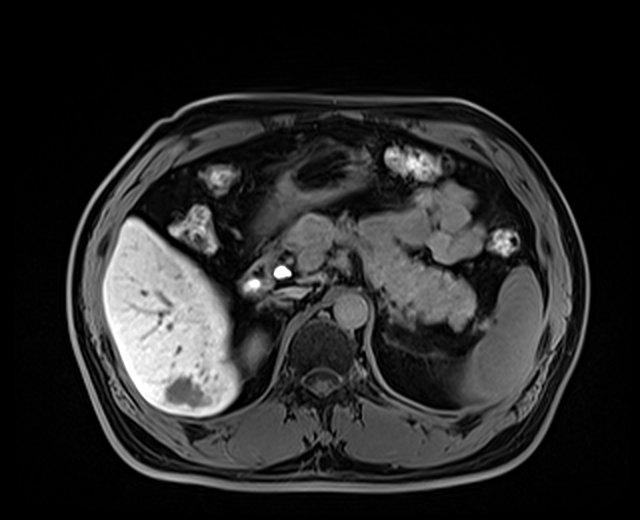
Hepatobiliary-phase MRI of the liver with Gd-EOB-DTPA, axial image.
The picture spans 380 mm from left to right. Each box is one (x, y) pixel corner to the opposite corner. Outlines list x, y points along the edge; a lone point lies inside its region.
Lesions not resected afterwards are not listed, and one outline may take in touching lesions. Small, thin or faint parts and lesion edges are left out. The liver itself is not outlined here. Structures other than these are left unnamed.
Spleen: (464, 268) to (539, 395). Focal liver lesion: (162, 374) to (213, 411), longest diameter 32 mm here.